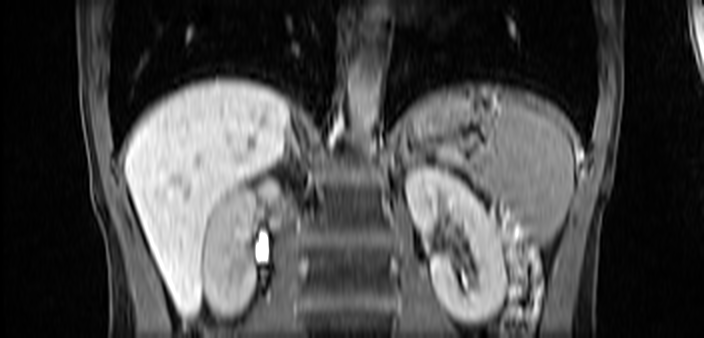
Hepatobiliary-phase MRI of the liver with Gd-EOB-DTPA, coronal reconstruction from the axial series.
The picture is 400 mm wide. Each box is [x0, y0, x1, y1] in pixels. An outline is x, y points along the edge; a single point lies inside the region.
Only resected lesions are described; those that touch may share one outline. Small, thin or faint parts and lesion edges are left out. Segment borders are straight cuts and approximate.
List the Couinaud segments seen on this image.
Couinaud segments V, VI and VII.
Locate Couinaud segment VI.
Outline 283,142 285,151 273,159 270,168 255,173 252,179 240,179 242,189 225,194 211,207 201,249 201,310 194,316 181,316 142,225 142,149 146,143.
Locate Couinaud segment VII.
Outline 201,79 238,79 241,85 263,85 265,90 286,100 285,109 291,125 285,128 283,141 146,142 146,133 138,127 158,109 158,101 178,95 182,85 198,85.
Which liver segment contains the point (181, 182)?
Couinaud segment VI.